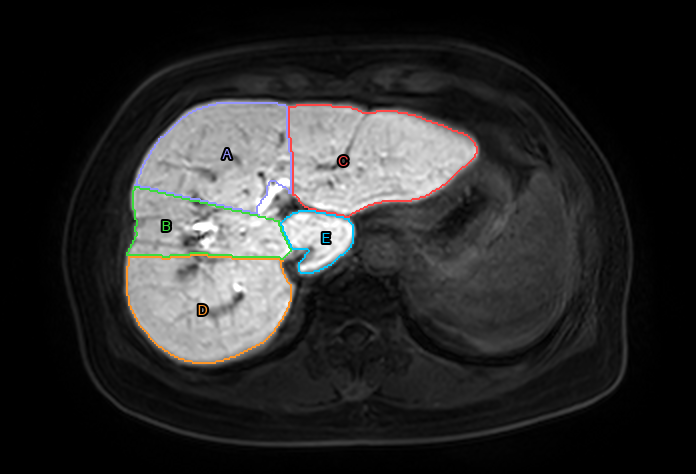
Gd-EOB-DTPA MRI, hepatobiliary phase, before liver resection, axial slice, with lettered outlines.
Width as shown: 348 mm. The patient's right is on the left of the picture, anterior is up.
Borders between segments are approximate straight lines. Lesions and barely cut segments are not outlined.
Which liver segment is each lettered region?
A: S4
B: S8
C: S2
D: S7
E: S1